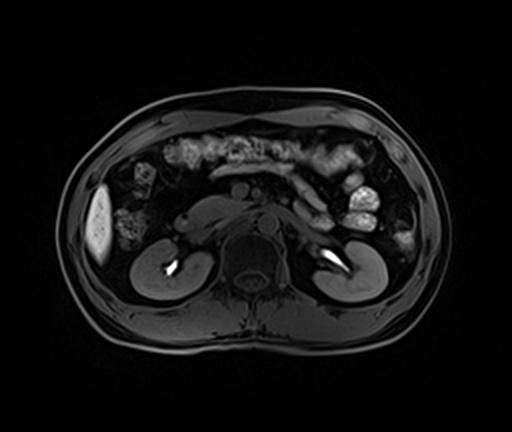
Liver MRI in the hepatobiliary phase after gadoxetic acid, axial image.
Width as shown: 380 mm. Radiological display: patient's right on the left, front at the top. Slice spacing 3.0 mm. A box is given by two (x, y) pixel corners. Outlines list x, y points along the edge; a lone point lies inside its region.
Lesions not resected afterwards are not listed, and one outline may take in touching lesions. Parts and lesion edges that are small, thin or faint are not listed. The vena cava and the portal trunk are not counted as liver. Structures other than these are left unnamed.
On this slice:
- Liver: (86, 184)-(109, 261)
- Right paraspinal muscle group: (132, 292)-(247, 337)
- Left paraspinal muscle group: (256, 298)-(373, 337)
No lesion that was later resected is cut by this slice.